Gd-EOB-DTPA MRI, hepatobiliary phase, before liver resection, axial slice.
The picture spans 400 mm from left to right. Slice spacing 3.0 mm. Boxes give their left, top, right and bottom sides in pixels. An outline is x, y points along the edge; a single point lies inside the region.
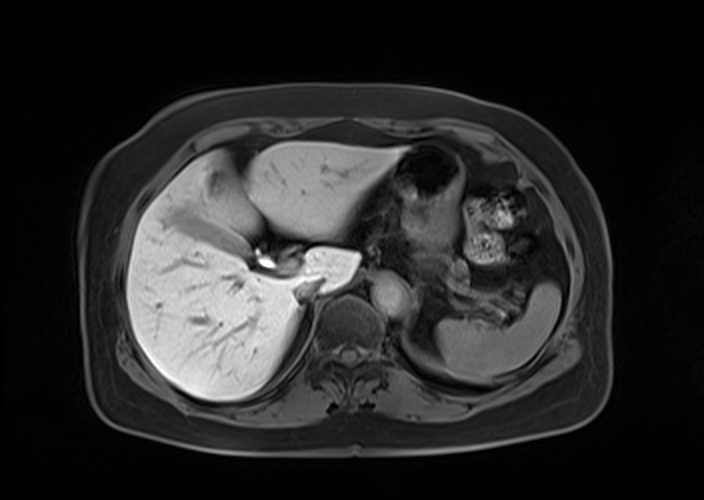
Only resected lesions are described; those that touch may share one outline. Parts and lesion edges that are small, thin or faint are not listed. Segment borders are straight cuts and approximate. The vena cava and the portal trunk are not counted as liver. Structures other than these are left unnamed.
{"liver": "outline (282, 142) (411, 149) (321, 237) (261, 211) (249, 231) (197, 215) (171, 220) (278, 280) (295, 280) (314, 246) (359, 256) (335, 289) (295, 284) (281, 355) (255, 391) (198, 397) (168, 379) (134, 333) (126, 299) (134, 236) (194, 160) (221, 156) (209, 176) (219, 192) (245, 186) (252, 162)", "spleen": "outline (544, 284) (559, 292) (557, 315) (525, 361) (473, 379) (452, 371) (440, 353) (438, 328) (442, 322) (511, 328) (526, 315) (532, 292)"}
This slice passes through no resected lesion.